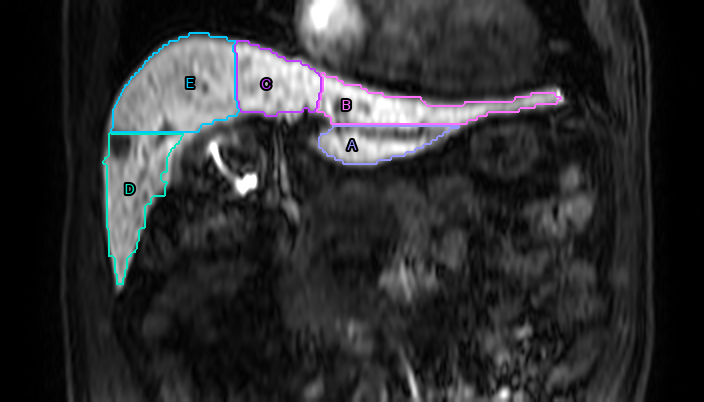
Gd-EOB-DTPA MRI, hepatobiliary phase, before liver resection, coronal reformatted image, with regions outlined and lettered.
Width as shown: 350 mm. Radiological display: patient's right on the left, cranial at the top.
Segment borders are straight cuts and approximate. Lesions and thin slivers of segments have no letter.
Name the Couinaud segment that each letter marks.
A: segment 3
B: segment 2
C: segment 4
D: segment 5
E: segment 8